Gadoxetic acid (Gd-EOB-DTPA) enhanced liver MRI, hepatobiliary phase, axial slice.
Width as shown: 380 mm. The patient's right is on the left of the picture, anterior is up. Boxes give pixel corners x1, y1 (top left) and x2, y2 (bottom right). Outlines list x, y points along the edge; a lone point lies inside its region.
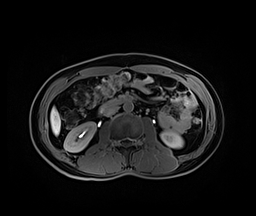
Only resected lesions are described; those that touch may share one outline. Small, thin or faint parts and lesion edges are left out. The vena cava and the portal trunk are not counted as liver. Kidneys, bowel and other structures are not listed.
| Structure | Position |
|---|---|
| liver | x1=51 y1=108 x2=59 y2=134 |
| right paraspinal muscle group (erector spinae) | x1=77 y1=150 x2=125 y2=172 |
| left paraspinal muscle group (erector spinae) | x1=131 y1=150 x2=176 y2=173 |